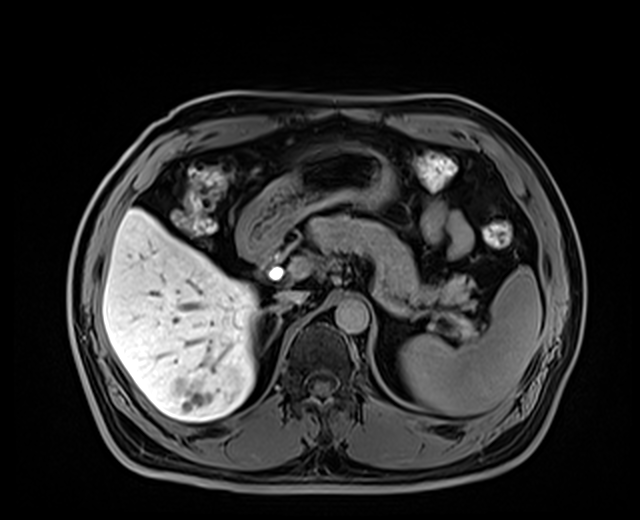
Liver MRI in the hepatobiliary phase after gadoxetic acid, axial slice.
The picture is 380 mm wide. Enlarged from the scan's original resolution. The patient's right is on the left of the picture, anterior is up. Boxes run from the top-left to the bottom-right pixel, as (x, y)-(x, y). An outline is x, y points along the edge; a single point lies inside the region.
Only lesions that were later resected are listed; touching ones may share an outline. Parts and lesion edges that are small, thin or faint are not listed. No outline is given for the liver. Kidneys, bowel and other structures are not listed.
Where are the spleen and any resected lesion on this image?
The spleen lies at outline (520, 270) (533, 276) (537, 341) (513, 387) (501, 399) (477, 411) (450, 411) (420, 399) (404, 373) (404, 346) (416, 338) (431, 338) (446, 350) (459, 352) (481, 342) (494, 323) (498, 294). The focal liver lesion is seen at outline (176, 378) (185, 378) (188, 382) (199, 378) (203, 382) (202, 392) (216, 388) (221, 391) (213, 396) (213, 401) (209, 405) (182, 413) (182, 400) (170, 399) (168, 393), longest diameter 31 mm here.